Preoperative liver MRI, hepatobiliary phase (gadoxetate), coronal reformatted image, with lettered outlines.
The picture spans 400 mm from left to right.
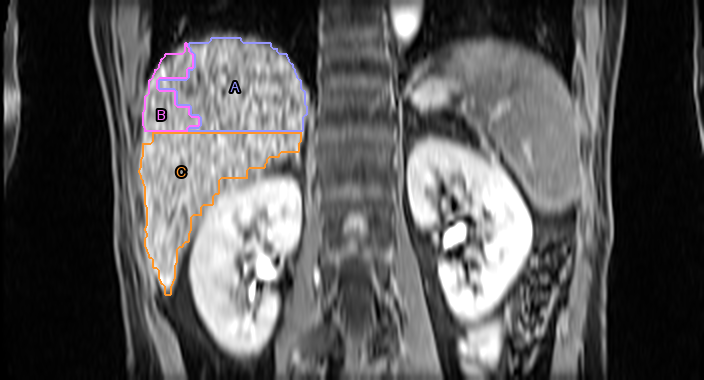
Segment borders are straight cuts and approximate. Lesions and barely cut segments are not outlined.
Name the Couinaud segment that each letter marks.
A: segment VII
B: segment VIII
C: segment VI